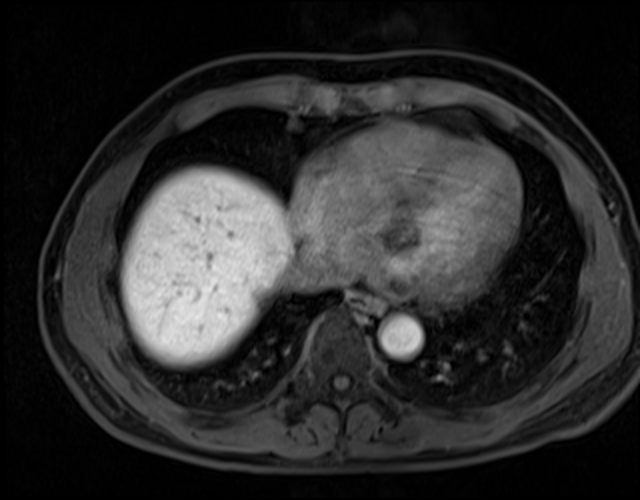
Preoperative liver MRI, hepatobiliary phase (gadoxetate), axial image.
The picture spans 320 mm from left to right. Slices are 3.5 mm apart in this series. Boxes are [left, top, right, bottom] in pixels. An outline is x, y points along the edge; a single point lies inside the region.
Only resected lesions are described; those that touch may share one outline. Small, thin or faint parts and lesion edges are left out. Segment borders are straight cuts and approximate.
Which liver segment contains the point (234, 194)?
Couinaud segment IV.
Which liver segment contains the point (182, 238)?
Couinaud segment VIII.
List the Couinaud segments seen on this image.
Couinaud segments IV, VII and VIII.
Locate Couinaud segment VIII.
Outline 174,176 264,238 283,246 281,261 269,285 124,285 132,230 148,200.
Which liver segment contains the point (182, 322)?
Couinaud segment VII.
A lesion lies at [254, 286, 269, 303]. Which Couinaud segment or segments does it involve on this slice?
Couinaud segment VII.